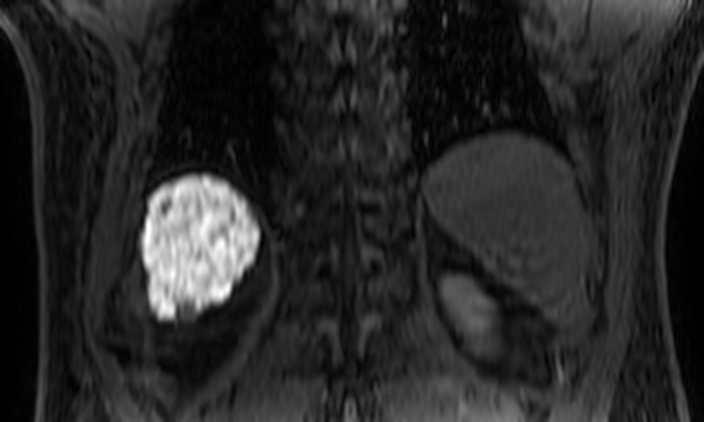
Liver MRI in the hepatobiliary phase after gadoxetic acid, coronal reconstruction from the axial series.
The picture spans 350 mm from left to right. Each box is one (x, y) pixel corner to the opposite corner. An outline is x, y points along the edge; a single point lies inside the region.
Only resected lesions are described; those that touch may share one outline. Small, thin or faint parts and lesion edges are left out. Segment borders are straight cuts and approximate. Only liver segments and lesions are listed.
{"segment 6": "(138, 185) to (261, 321)"}